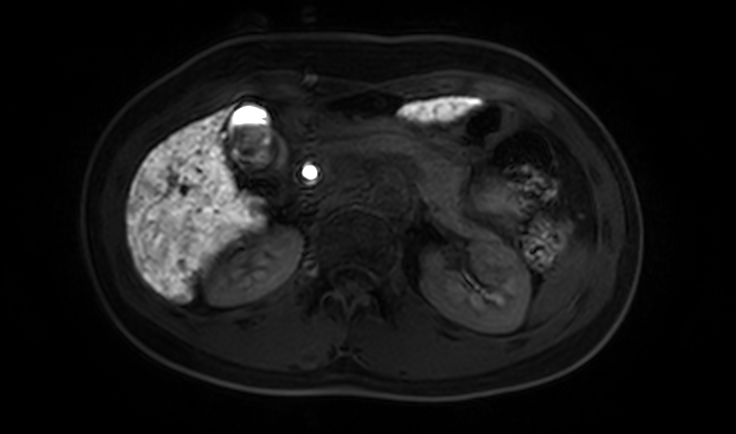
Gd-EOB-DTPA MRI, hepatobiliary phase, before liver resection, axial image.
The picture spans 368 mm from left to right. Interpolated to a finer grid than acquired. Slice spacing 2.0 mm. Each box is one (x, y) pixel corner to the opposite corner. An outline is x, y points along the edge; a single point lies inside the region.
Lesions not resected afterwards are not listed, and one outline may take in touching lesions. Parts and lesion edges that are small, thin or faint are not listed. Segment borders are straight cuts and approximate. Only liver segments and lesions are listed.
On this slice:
- Segment III: outline 460,98 479,101 474,103 463,114 463,117 455,119 416,119 398,111 416,102 431,102 432,100 447,102
- Segment V: outline 226,106 233,107 225,118 221,155 251,223 237,229 126,243 124,210 132,180 146,156 198,118
- Segment VI: outline 238,228 241,229 193,272 183,303 164,301 144,285 128,251 130,242
No lesion that was later resected is cut by this slice.